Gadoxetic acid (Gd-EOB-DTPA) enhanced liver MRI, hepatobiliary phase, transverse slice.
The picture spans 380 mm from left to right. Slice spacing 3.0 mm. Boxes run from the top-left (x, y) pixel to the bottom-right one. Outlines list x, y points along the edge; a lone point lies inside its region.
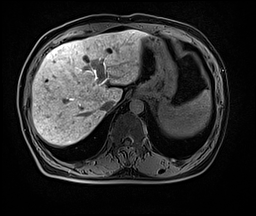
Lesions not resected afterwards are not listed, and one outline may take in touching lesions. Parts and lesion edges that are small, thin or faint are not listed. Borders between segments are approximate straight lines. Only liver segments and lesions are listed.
Segment I occupies outline 109,87 118,87 122,90 121,96 116,102 111,100 104,101 101,95 102,90 104,88. Segment II lies at outline 126,30 136,30 145,33 145,35 142,36 139,40 140,51 138,72 135,78 127,83 112,83 108,79 108,74 105,70 103,61 98,58 96,49 91,37 100,34 116,33. Segment IV: outline 89,37 97,58 90,61 85,57 84,60 89,63 90,68 95,72 96,80 105,86 100,94 40,68 43,60 53,49 65,43. Segment VII occupies outline 100,108 105,112 99,122 84,137 69,144 60,145 46,140 38,132 34,123 49,121 60,117 76,115. Segment VIII: outline 39,69 69,83 81,86 85,89 100,95 104,102 99,108 76,114 60,116 49,120 34,122 32,115 32,85.
No lesion that was later resected is cut by this slice.